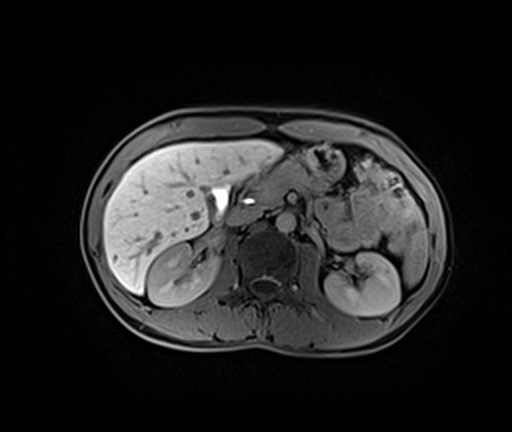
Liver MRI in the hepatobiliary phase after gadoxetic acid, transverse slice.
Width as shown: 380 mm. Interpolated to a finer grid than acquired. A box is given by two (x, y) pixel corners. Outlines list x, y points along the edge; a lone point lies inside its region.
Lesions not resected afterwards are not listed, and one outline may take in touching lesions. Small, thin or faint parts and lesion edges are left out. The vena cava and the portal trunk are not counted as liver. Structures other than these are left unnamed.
On this slice:
- Liver: outline (246, 140) (269, 142) (279, 148) (279, 155) (267, 163) (262, 163) (255, 171) (241, 179) (210, 183) (205, 188) (205, 229) (189, 239) (176, 241) (162, 249) (147, 266) (143, 278) (143, 291) (130, 291) (114, 275) (108, 263) (104, 243) (106, 208) (124, 174) (144, 156) (168, 146)
- Spleen: outline (416, 226) (421, 226) (427, 232) (427, 259) (419, 277) (415, 281) (408, 281) (404, 269) (404, 258) (408, 251) (412, 232)
- Right paraspinal muscle group (erector spinae): outline (216, 306) (227, 306) (232, 312) (236, 308) (255, 310) (257, 329) (250, 331) (245, 336) (245, 341) (224, 341) (219, 335) (200, 337) (174, 331) (154, 317) (156, 310) (187, 310) (201, 316) (206, 310)
- Left paraspinal muscle group (erector spinae): outline (292, 304) (298, 314) (323, 316) (330, 320) (379, 322) (379, 327) (369, 337) (351, 345) (282, 345) (276, 341) (272, 333) (272, 324) (274, 318)
No resected lesion lies on this slice.